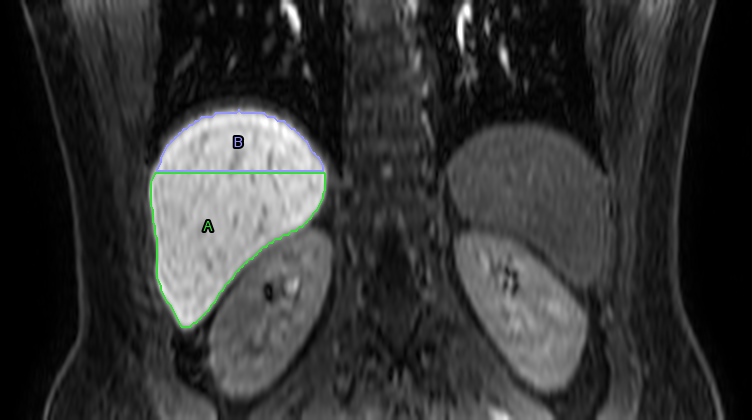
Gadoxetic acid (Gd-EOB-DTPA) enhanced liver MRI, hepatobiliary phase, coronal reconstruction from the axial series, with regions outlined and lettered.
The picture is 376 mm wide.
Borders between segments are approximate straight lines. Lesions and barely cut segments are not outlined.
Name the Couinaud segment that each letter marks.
A: segment 6
B: segment 7